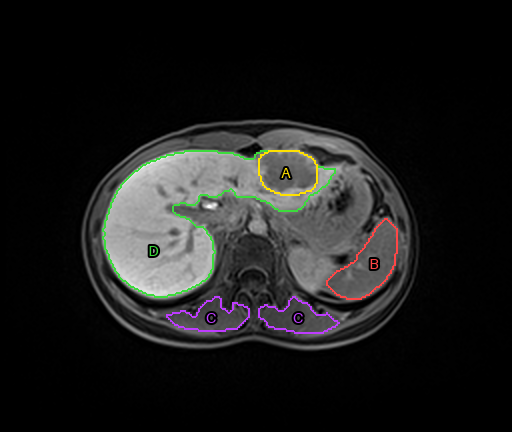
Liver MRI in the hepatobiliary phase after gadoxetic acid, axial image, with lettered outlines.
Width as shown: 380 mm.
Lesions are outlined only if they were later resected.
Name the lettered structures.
A: lesion (later resected)
B: spleen
C: paraspinal muscle group (erector spinae)
D: liver